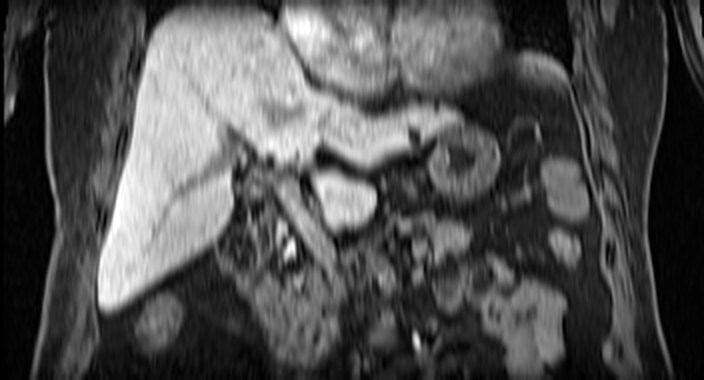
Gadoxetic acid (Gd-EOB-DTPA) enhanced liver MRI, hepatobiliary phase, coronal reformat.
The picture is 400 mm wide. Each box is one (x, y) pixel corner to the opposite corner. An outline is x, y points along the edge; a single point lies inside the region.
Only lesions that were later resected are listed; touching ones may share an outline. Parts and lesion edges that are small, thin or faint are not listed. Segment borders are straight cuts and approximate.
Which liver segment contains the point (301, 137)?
Segment 4.
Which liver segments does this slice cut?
Segments 1, 2, 4, 5 and 8.
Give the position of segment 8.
(120, 0) to (329, 184).
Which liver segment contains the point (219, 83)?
Segment 8.
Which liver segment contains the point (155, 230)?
Segment 5.